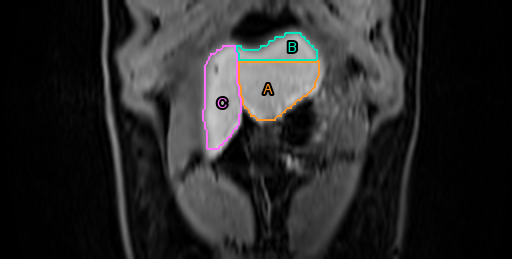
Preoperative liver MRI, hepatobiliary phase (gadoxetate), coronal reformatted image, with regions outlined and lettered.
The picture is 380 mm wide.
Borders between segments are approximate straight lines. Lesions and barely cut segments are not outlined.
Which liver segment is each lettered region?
A: segment III
B: segment II
C: segment IV